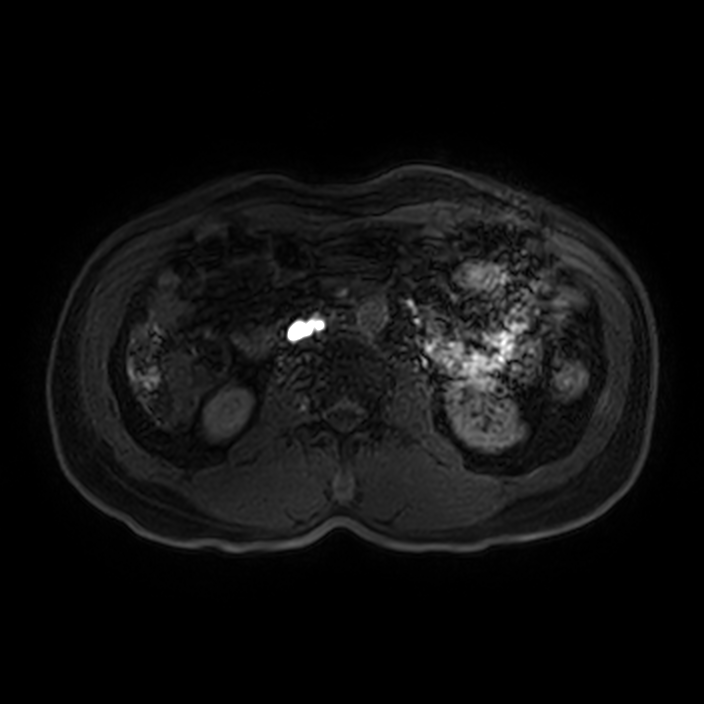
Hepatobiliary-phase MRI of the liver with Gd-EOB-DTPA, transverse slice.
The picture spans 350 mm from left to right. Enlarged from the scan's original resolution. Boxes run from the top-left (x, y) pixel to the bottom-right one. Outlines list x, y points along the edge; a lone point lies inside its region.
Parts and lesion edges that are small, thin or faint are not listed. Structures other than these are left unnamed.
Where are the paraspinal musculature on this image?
The right paraspinal musculature lies at (200, 440) to (341, 523). The left paraspinal musculature is seen at (360, 446) to (503, 531).